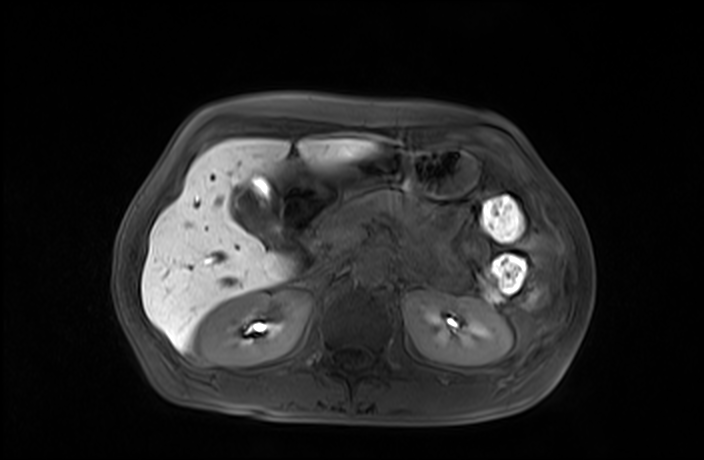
Liver MRI in the hepatobiliary phase after gadoxetic acid, axial slice.
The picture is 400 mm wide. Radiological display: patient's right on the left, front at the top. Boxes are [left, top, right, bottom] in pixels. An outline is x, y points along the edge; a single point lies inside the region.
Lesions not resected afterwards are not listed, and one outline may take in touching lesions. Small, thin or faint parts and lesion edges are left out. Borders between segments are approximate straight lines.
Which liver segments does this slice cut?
Segments 3, 4, 5 and 6.
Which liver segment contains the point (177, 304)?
Segment 6.
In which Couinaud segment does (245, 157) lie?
Segment 4.